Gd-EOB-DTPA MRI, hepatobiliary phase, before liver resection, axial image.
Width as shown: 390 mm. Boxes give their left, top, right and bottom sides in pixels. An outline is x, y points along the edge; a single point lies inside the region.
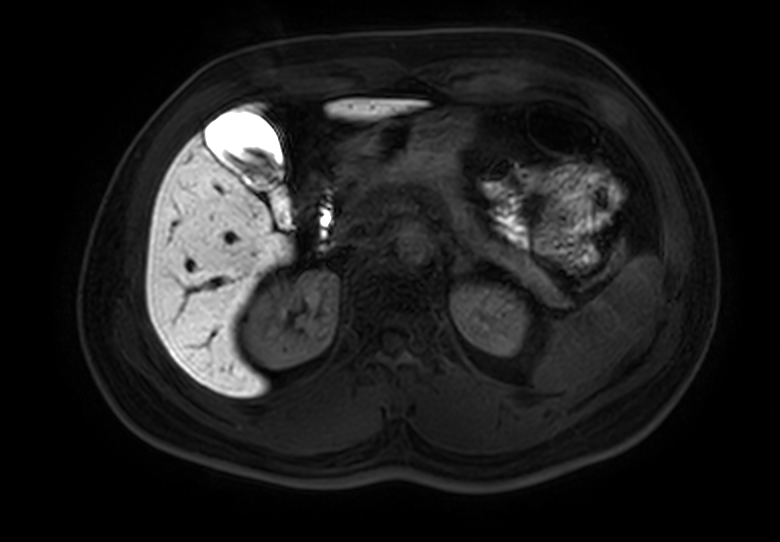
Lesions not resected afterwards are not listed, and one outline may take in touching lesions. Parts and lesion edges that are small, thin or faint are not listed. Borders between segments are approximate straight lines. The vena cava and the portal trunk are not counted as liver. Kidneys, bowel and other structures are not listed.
Liver: outline (192, 136) (199, 138) (205, 153) (261, 206) (269, 229) (289, 244) (289, 253) (283, 258) (289, 261) (268, 269) (235, 314) (237, 347) (269, 384) (263, 395) (253, 399) (230, 399) (212, 393) (184, 375) (162, 349) (144, 303) (144, 270) (150, 259) (148, 236) (158, 207) (158, 192) and outline (348, 98) (401, 98) (402, 100) (425, 100) (429, 105) (425, 109) (412, 109) (411, 111) (406, 111) (391, 119) (370, 121) (369, 123) (344, 123) (341, 119) (326, 115) (328, 113) (326, 111) (326, 104) (328, 102) (339, 102) (340, 100) (347, 100). The spleen is seen at outline (640, 256) (649, 256) (661, 272) (661, 301) (647, 329) (627, 351) (587, 381) (550, 389) (549, 393) (538, 389) (534, 366) (544, 357) (558, 324) (579, 316) (594, 300) (603, 298) (618, 274). The right paraspinal musculature occupies outline (360, 368) (381, 368) (389, 376) (391, 407) (383, 412) (381, 425) (339, 447) (278, 449) (256, 433) (254, 422) (268, 408) (287, 402) (316, 380). The left paraspinal musculature lies at outline (444, 362) (453, 362) (476, 380) (505, 390) (518, 406) (541, 410) (543, 419) (533, 439) (521, 449) (501, 453) (454, 453) (424, 439) (414, 429) (402, 403) (402, 380) (406, 374) (443, 374).
This slice passes through no resected lesion.